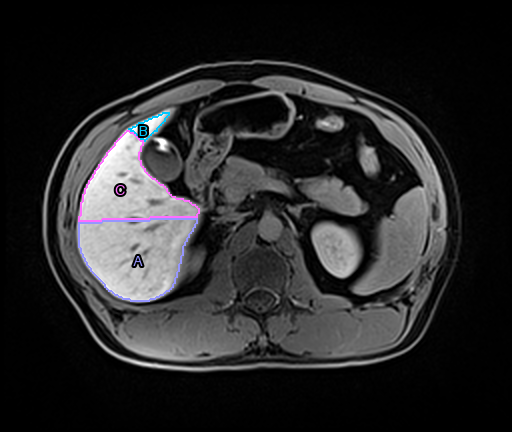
Hepatobiliary-phase MRI of the liver with Gd-EOB-DTPA, axial image, with lettered outlines.
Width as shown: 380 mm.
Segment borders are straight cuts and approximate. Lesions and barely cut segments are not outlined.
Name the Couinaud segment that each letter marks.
A: segment VI
B: segment IV
C: segment V